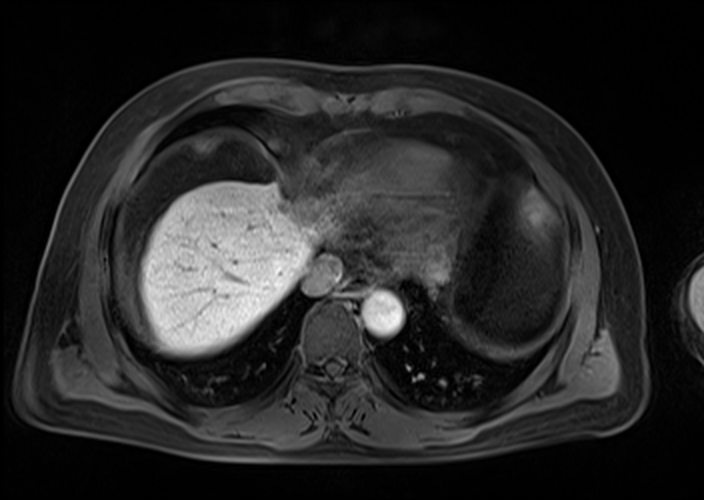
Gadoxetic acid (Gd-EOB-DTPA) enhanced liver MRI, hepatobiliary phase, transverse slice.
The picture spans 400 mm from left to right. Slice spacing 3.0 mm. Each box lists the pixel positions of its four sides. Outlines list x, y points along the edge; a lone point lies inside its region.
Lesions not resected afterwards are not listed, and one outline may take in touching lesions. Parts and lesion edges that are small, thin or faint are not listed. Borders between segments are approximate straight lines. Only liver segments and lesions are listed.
Segment IV occupies outline (246, 184) (277, 186) (279, 199) (286, 210) (296, 202) (307, 202) (309, 213) (313, 216) (313, 221) (305, 224) (305, 237) (309, 248) (307, 263) (298, 261) (256, 198) (248, 191). Segment VII is seen at left=142, top=292, right=285, bottom=355. Segment VIII is seen at outline (212, 182) (243, 182) (291, 253) (303, 264) (303, 275) (287, 293) (140, 291) (142, 258) (154, 226) (180, 196). The focal liver lesion is seen at left=290, top=202, right=317, bottom=225, lying in segment IV, partly also segment II, 16 mm across on this slice, darker than the surrounding parenchyma.